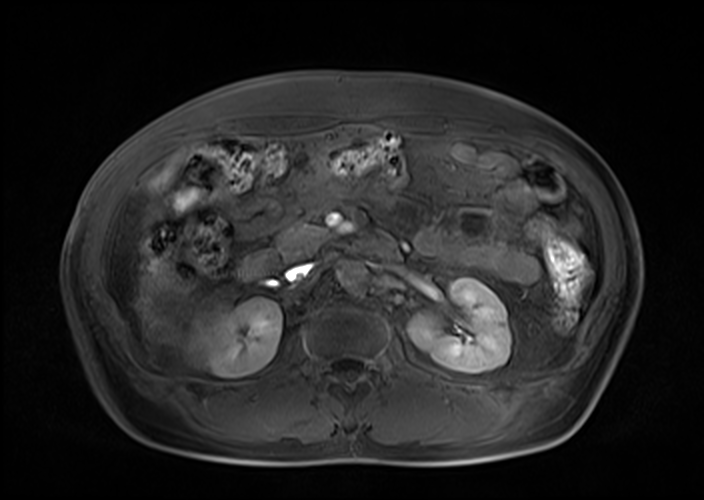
Preoperative liver MRI, hepatobiliary phase (gadoxetate), axial image.
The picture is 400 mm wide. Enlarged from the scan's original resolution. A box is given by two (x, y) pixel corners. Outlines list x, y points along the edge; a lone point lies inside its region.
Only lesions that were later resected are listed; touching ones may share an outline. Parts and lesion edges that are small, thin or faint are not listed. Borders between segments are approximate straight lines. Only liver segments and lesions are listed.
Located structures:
- Couinaud segment VI: (169, 304)
- Liver lesion: outline (162, 264) (167, 264) (184, 294) (197, 298) (197, 311) (189, 325) (181, 326) (175, 343) (152, 339) (144, 325) (140, 297) (142, 280) (146, 272) (153, 272); in Couinaud segment VI; longest diameter 46 mm here